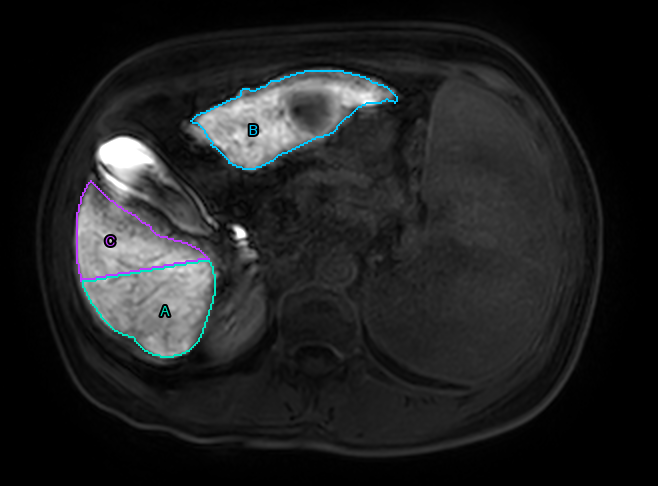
Preoperative liver MRI, hepatobiliary phase (gadoxetate), transverse slice, with lettered outlines.
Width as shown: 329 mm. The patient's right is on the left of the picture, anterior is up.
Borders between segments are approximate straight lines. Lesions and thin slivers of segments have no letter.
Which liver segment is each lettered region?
A: segment VI
B: segment III
C: segment V